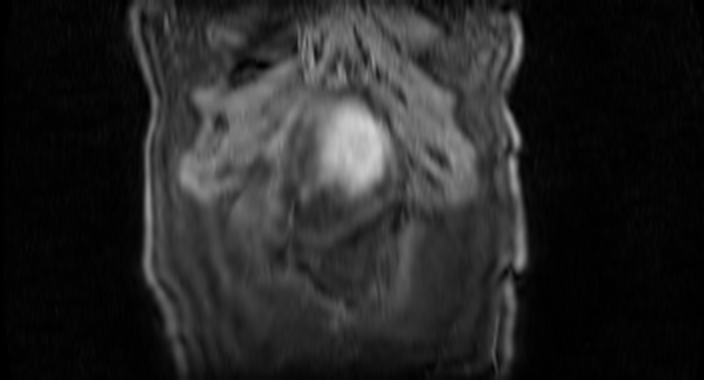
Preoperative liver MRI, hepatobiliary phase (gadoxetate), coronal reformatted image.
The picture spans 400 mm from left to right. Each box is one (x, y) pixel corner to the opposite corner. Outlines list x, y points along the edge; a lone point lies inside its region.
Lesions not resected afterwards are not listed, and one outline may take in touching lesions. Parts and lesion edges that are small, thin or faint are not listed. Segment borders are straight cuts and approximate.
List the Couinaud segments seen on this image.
Segments 2, 3 and 4.
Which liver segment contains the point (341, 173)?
Segment 3.